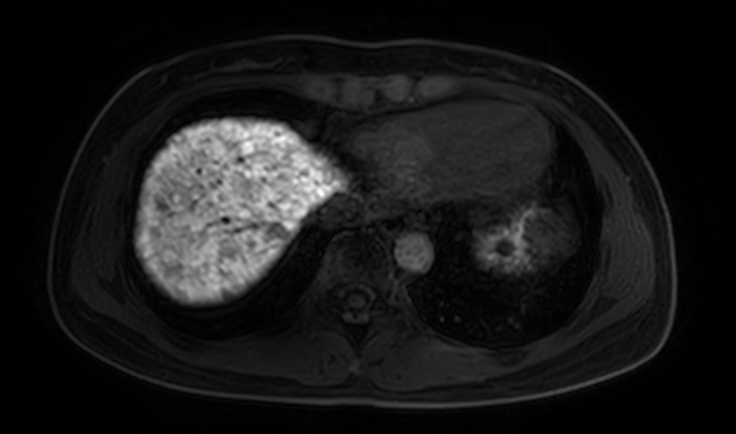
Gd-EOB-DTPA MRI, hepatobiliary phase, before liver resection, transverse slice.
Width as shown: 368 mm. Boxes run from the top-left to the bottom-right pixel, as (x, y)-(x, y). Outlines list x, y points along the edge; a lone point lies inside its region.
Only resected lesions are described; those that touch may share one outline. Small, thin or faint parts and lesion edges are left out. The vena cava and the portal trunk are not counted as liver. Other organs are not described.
The liver is seen at outline (220, 120) (265, 120) (287, 126) (327, 156) (339, 174) (339, 183) (323, 194) (323, 199) (287, 240) (279, 259) (255, 283) (219, 301) (188, 299) (166, 289) (140, 263) (138, 216) (142, 188) (152, 162) (172, 138) (190, 126) and outline (524, 210) (529, 210) (530, 220) (540, 214) (567, 218) (575, 230) (575, 241) (559, 265) (542, 269) (528, 259) (529, 271) (520, 277) (488, 265) (478, 253) (476, 236) (478, 232) (509, 224). The liver lesion is seen at outline (502, 240) (509, 240) (510, 242) (513, 242) (513, 245) (515, 246) (515, 251) (513, 252) (513, 255) (510, 255) (509, 257) (502, 257) (501, 255) (498, 255) (498, 252) (496, 251) (496, 246) (498, 245) (498, 242) (501, 242) and outline (540, 214) (559, 214) (567, 218) (575, 230) (575, 241) (569, 255) (551, 269) (534, 265) (524, 251) (524, 230) (528, 222), measuring 29 mm on this slice (largest piece), darker than the surrounding parenchyma.